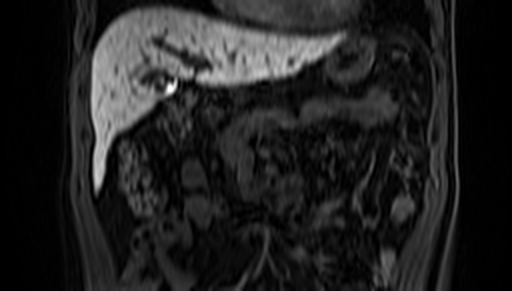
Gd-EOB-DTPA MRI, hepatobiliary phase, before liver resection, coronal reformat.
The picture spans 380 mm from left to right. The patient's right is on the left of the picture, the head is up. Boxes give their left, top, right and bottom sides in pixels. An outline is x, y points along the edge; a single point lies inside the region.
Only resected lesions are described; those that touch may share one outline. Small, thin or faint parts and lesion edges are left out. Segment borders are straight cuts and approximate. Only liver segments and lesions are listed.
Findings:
- Couinaud segment II: outline (214, 20) (218, 20) (220, 24) (234, 24) (236, 28) (260, 28) (262, 32) (294, 32) (296, 36) (329, 36) (331, 32) (342, 32) (343, 39) (339, 39) (322, 56) (209, 56)
- Couinaud segment III: outline (210, 57) (315, 57) (315, 59) (302, 64) (296, 72) (290, 72) (288, 76) (276, 76) (274, 80) (251, 80) (248, 84) (201, 84) (198, 73) (212, 67)
- Couinaud segment IV: outline (151, 4) (164, 4) (167, 8) (186, 8) (189, 12) (208, 16) (213, 20) (207, 55) (183, 57) (183, 63) (191, 69) (190, 76) (177, 76) (175, 72) (163, 72) (161, 68) (142, 67) (146, 43) (144, 33)
- Couinaud segment V: outline (92, 81) (127, 81) (135, 97) (146, 97) (151, 102) (137, 120) (133, 120) (127, 128) (119, 128) (113, 134) (105, 150) (103, 172) (98, 185) (94, 180) (96, 130) (92, 120)
- Couinaud segment VIII: outline (135, 8) (147, 8) (141, 67) (136, 72) (130, 72) (127, 80) (92, 80) (92, 61) (98, 41) (119, 16) (124, 16)
No lesion that was later resected is cut by this slice.